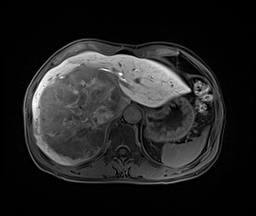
Gd-EOB-DTPA MRI, hepatobiliary phase, before liver resection, transverse slice.
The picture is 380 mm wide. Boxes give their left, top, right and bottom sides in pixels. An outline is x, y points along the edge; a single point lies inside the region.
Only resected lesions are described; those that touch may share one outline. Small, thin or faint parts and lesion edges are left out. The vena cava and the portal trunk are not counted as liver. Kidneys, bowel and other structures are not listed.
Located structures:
- Liver: outline (86, 51) (98, 52) (105, 56) (134, 55) (152, 60) (168, 68) (189, 86) (191, 91) (186, 90) (175, 97) (150, 105) (131, 98) (121, 89) (121, 96) (127, 98) (129, 102) (111, 120) (104, 145) (96, 155) (89, 159) (65, 164) (48, 155) (38, 145) (33, 127) (33, 96) (50, 68) (59, 65) (69, 57)
- Spleen: outline (206, 128) (208, 128) (209, 130) (206, 134) (204, 143) (199, 152) (191, 160) (179, 166) (168, 165) (163, 161) (162, 149) (166, 144) (183, 145) (189, 143) (190, 141) (192, 141) (196, 137) (200, 136)
- Lesion: outline (85, 66) (100, 67) (108, 73) (120, 88) (121, 99) (115, 114) (109, 121) (104, 145) (93, 157) (77, 161) (59, 155) (45, 143) (41, 133) (40, 97) (47, 88) (55, 84) (62, 76) (76, 68); longest diameter 146 mm here; hypointense relative to the liver